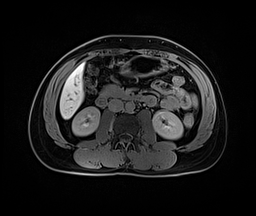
Liver MRI in the hepatobiliary phase after gadoxetic acid, transverse slice.
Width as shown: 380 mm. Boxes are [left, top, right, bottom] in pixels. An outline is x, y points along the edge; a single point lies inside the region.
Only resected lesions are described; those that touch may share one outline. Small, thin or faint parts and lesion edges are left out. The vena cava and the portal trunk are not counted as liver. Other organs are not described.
The liver lies at [60, 64, 83, 118]. Right back muscle group (paraspinal): [74, 144, 123, 167]. The left back muscle group (paraspinal) occupies [127, 147, 176, 169].